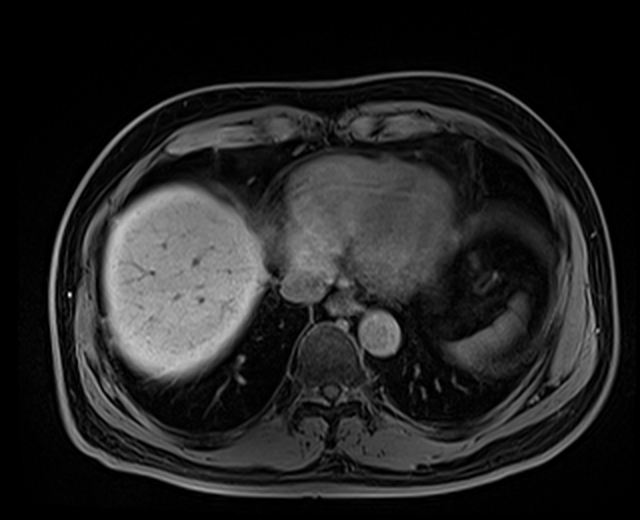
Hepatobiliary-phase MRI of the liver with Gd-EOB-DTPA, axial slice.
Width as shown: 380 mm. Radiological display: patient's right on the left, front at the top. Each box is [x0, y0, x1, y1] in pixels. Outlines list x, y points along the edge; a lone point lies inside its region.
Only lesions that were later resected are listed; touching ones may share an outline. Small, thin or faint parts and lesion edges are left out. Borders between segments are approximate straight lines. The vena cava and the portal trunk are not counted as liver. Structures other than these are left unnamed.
The liver lies at outline 170,186 201,190 231,208 259,244 261,273 245,319 213,359 179,375 152,375 134,365 118,343 110,323 104,270 108,242 116,222 136,202. Spleen: outline 516,294 527,296 527,313 523,327 503,349 496,351 479,369 462,363 450,353 446,347 448,342 461,342 491,326 496,318 510,309 510,300.